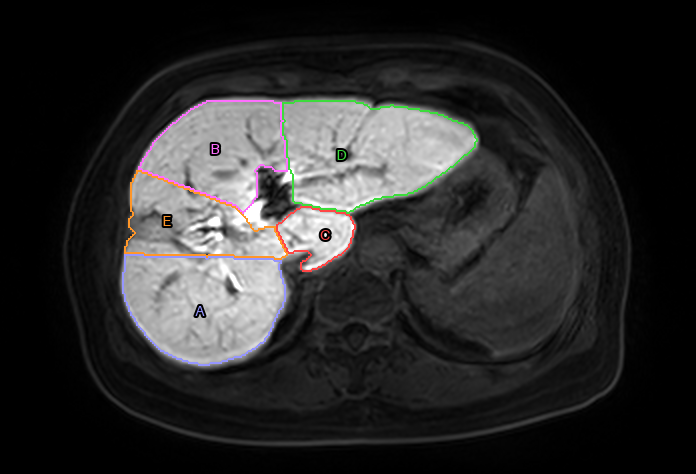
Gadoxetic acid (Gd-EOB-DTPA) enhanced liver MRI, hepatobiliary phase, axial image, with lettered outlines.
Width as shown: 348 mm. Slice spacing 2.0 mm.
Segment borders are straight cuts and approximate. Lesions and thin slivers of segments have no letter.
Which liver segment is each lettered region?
A: Couinaud segment VII
B: Couinaud segment IV
C: Couinaud segment I
D: Couinaud segment II
E: Couinaud segment VIII